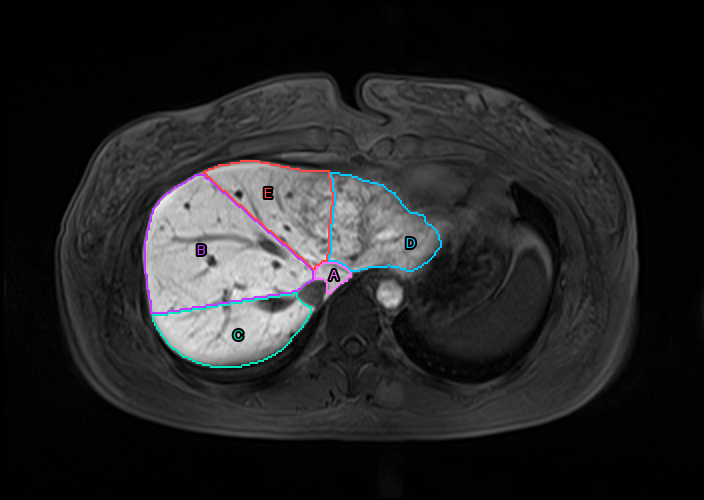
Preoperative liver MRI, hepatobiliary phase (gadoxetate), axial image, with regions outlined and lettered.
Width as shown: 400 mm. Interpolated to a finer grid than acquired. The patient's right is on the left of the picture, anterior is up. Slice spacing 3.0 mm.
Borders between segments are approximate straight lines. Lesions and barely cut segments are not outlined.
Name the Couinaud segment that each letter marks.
A: segment I (caudate lobe)
B: segment VIII (right anterior section, superior)
C: segment VII (right posterior section, superior)
D: segment II (left lateral section, superior)
E: segment IV (left medial section)